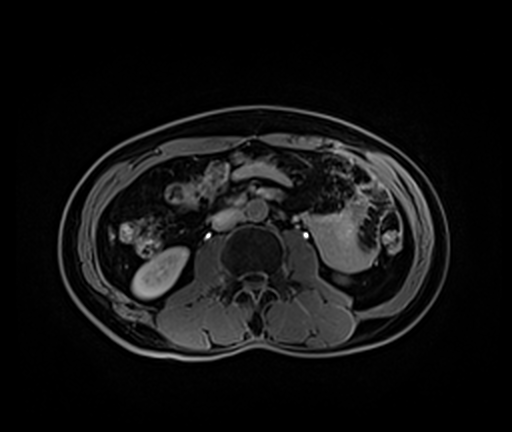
Gadoxetic acid (Gd-EOB-DTPA) enhanced liver MRI, hepatobiliary phase, axial slice.
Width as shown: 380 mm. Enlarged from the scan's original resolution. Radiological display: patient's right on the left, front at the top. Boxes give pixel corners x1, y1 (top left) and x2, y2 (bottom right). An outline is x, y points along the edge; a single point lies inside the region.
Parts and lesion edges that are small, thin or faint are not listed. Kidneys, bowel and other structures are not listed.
{"right paraspinal muscle group (erector spinae)": "x1=156 y1=296 x2=249 y2=349", "left paraspinal muscle group (erector spinae)": "x1=266 y1=292 x2=353 y2=345"}